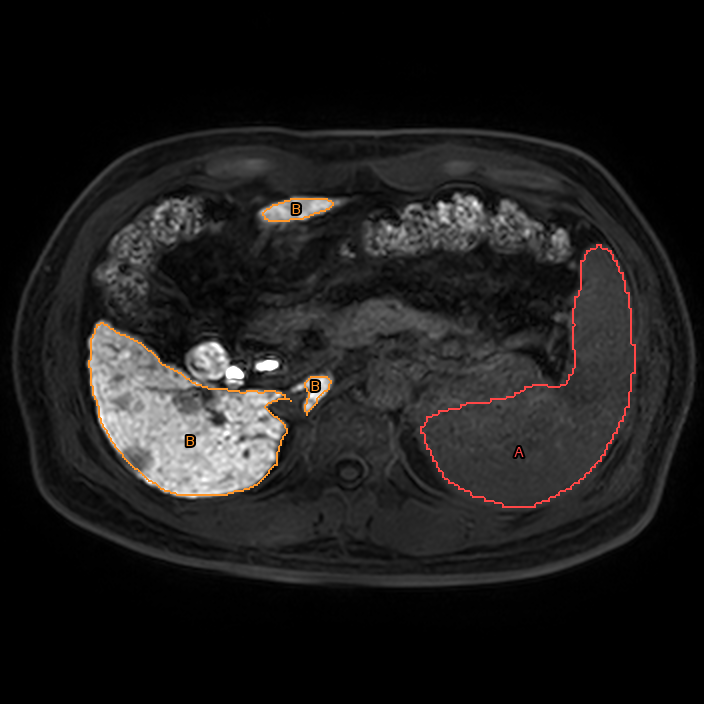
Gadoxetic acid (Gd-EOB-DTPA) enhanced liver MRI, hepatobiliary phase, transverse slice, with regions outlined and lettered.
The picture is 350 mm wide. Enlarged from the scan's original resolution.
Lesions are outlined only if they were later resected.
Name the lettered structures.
A: spleen
B: liver